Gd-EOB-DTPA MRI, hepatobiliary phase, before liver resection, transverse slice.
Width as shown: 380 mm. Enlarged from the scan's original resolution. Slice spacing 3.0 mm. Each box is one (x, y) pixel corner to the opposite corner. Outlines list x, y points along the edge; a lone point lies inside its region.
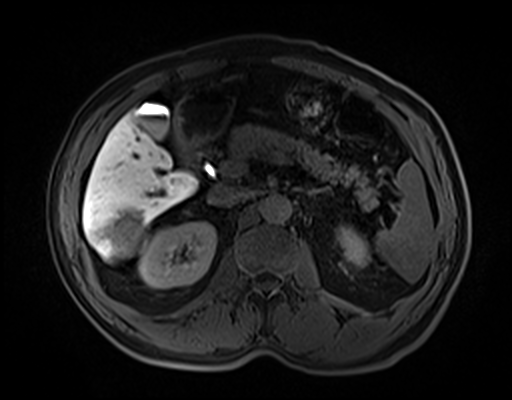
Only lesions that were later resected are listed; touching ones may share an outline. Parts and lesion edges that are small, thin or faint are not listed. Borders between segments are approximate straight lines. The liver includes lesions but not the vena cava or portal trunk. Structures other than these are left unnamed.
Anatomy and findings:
- Liver: outline 124,116 129,116 156,146 167,152 171,158 172,172 189,174 195,180 195,189 147,222 143,237 131,255 114,257 113,261 108,263 88,241 82,218 86,188 94,162 108,134
- Spleen: outline 410,164 415,164 419,168 423,178 433,226 425,269 415,279 404,277 383,255 380,255 376,243 398,223 404,203 402,170
- Right paraspinal musculature: outline 216,304 229,304 229,317 234,324 240,304 257,306 261,312 261,329 255,332 249,343 237,349 176,349 146,331 146,324 183,324 199,314 202,308 211,308
- Left paraspinal musculature: outline 304,300 329,306 340,330 350,320 374,316 383,316 389,327 377,340 377,345 359,357 343,361 306,357 294,351 291,343 282,341 274,325 278,308 289,306 297,312
- Hepatic lesion: outline 124,208 135,208 143,216 143,237 129,253 120,255 104,235 104,226; located in Couinaud segment VI; measuring 37 mm on this slice; hypointense relative to the liver